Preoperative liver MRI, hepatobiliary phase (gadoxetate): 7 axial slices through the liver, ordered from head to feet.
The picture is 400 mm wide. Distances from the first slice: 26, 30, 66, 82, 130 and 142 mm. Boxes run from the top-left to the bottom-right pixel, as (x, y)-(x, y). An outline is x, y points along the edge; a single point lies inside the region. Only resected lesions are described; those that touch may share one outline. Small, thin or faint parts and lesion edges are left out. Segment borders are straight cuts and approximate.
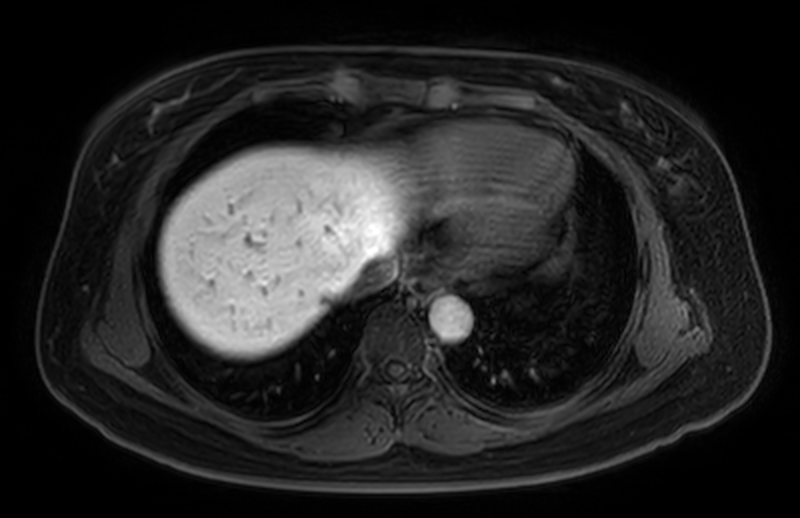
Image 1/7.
Cuts S2, S4, S7 and S8.
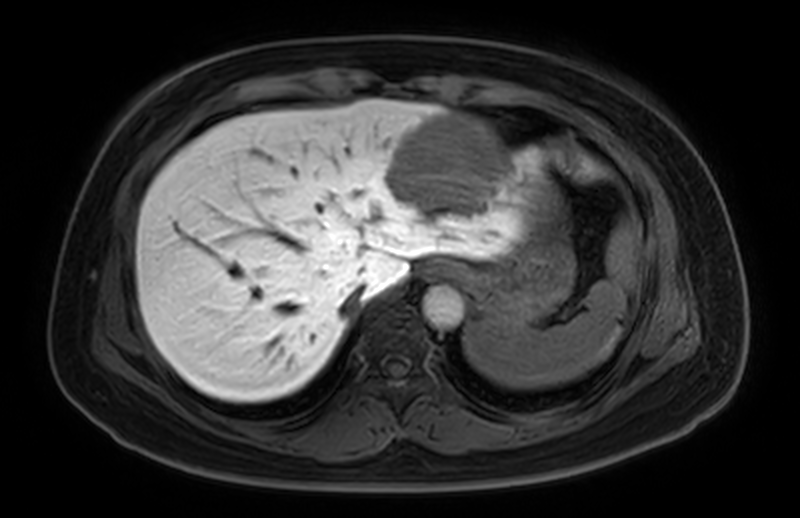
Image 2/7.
Cuts S1, S2, S4, S7 and S8. Liver lesion at (386, 114)-(521, 223), lying in S2, longest diameter 68 mm here, hypointense to the surrounding liver.
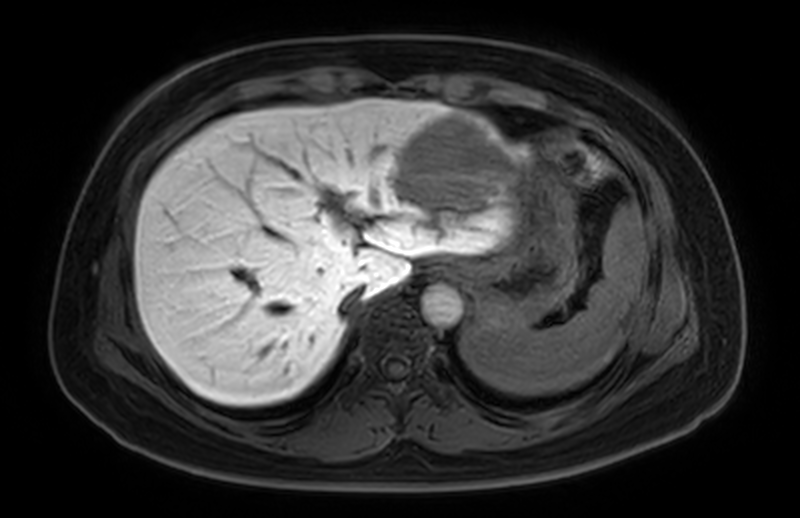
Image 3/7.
Cuts S1, S2, S4, S7 and S8. Liver lesion at (388, 112)-(517, 217), in S2, measuring 66 mm on this slice, hypointense relative to the liver.
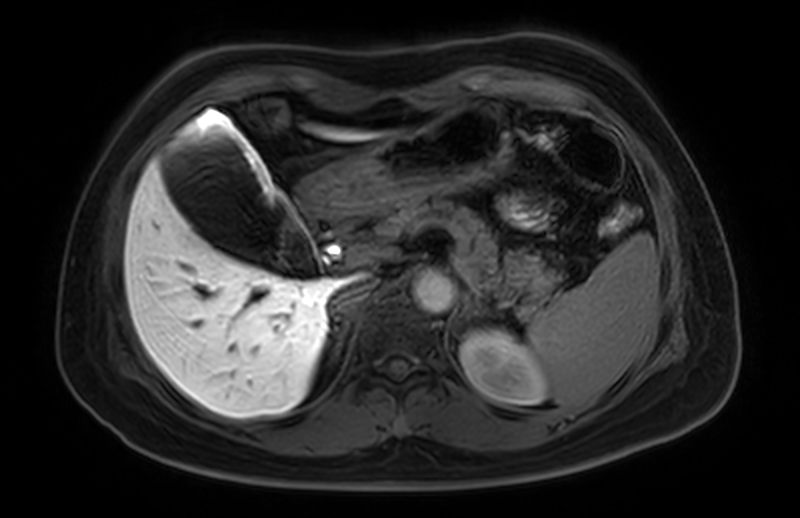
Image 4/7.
Cuts S3, S5 and S6.
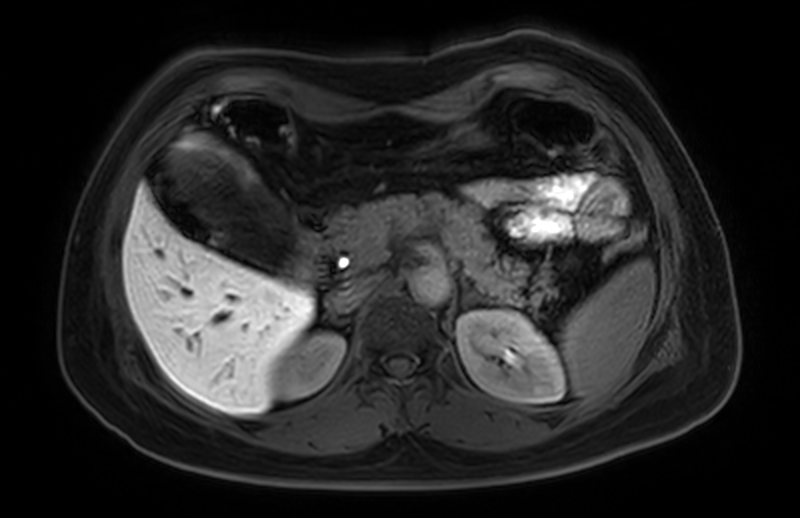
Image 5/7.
Cuts S5 and S6.
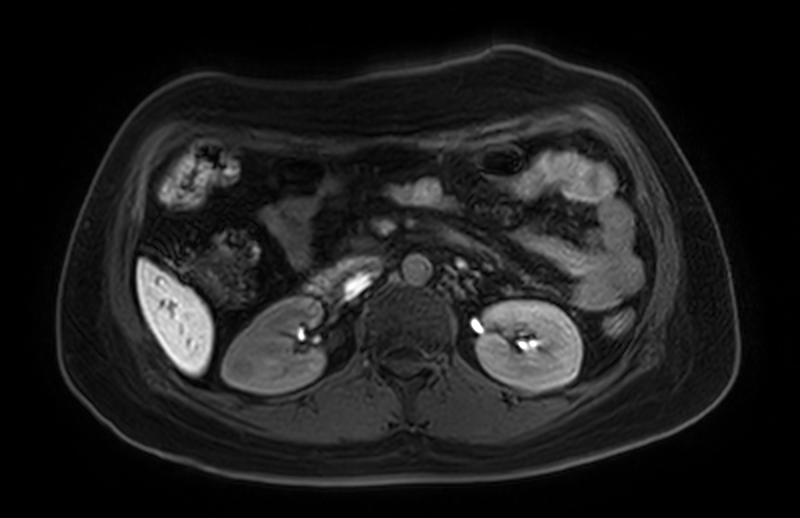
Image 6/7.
Cuts the liver.
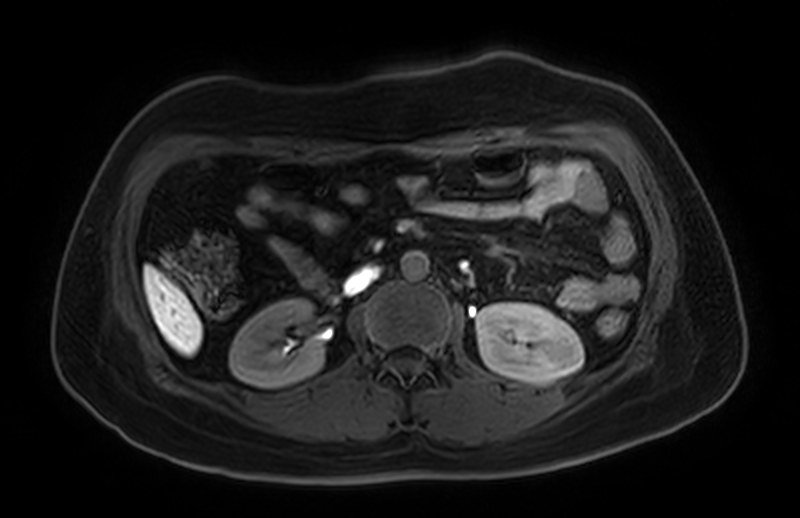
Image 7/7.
Cuts the liver.
Impression: liver lesion in S2, extending into S3, up to 70 mm across; later resected. Pathology result on record: hepatocellular adenoma.